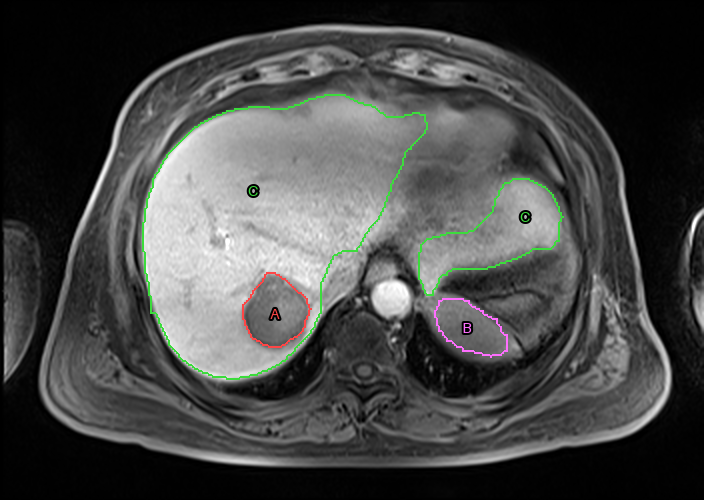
Gadoxetic acid (Gd-EOB-DTPA) enhanced liver MRI, hepatobiliary phase, axial slice, with lettered outlines.
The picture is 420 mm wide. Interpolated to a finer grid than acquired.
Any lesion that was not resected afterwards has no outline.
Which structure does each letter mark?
A: focal liver lesion (later resected)
B: spleen
C: liver